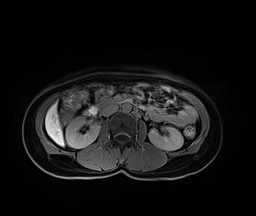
Hepatobiliary-phase MRI of the liver with Gd-EOB-DTPA, transverse slice.
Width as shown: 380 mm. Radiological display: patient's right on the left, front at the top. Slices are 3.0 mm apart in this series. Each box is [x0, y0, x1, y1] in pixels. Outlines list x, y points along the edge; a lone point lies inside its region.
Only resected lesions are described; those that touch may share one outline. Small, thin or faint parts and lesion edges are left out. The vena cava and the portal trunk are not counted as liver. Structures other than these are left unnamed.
The liver occupies outline 55,104 56,104 57,121 62,134 63,145 57,143 49,135 46,129 46,115 50,108. The right paraspinal muscle group (erector spinae) lies at outline 101,148 105,148 106,150 117,149 119,151 119,159 115,164 115,166 112,167 110,170 98,170 90,168 85,166 78,160 77,156 79,152 92,151. The left paraspinal muscle group (erector spinae) occupies outline 137,148 162,152 166,154 167,161 162,166 149,170 132,167 127,163 124,158 124,151 126,149 136,150.